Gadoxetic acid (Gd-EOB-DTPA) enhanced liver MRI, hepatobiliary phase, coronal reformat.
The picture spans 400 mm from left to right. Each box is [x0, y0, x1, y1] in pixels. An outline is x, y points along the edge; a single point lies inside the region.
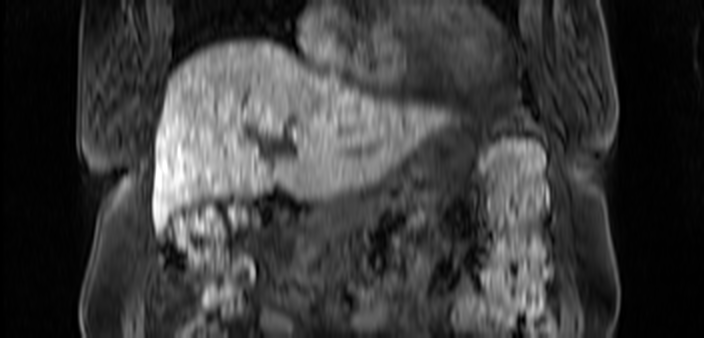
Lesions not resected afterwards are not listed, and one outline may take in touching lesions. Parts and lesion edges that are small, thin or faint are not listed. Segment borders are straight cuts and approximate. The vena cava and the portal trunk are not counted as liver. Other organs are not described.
{"liver": "[152, 37, 455, 237]"}
This slice passes through no resected lesion.